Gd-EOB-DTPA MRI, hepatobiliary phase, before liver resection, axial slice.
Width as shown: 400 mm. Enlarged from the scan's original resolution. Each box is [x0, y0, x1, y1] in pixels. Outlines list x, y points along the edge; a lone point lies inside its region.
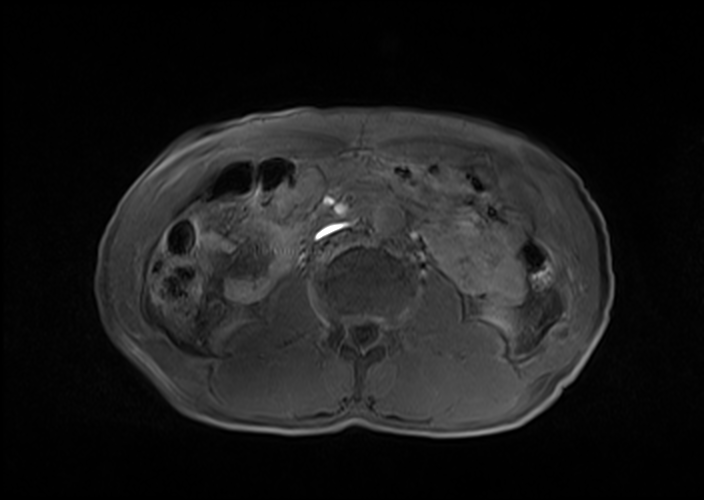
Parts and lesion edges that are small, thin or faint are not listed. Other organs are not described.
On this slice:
- Right back muscle group (paraspinal): [212, 340, 351, 417]
- Left back muscle group (paraspinal): [364, 346, 511, 423]